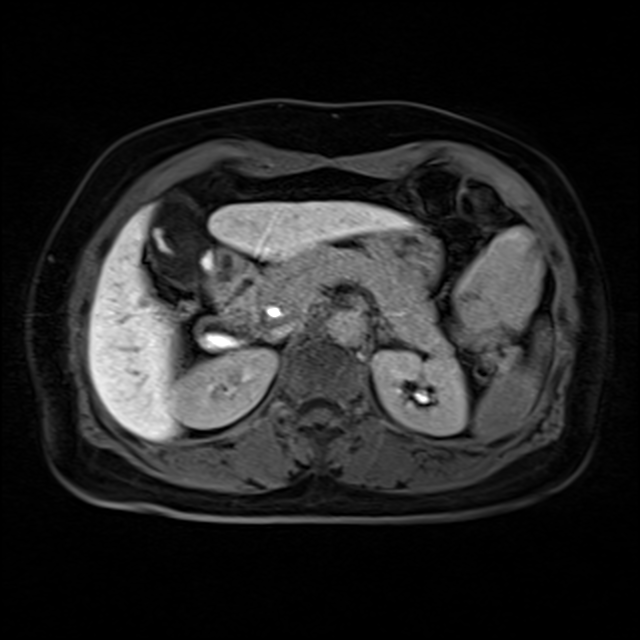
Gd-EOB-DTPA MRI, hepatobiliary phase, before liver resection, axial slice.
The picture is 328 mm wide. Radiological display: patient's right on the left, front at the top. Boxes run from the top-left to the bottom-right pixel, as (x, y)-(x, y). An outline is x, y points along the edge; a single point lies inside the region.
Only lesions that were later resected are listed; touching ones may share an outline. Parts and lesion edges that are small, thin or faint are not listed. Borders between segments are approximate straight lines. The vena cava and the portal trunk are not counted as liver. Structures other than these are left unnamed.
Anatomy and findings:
- Liver: (88, 202)-(179, 439) and (206, 200)-(423, 261)
- Spleen: (476, 372)-(541, 435)
- Right paraspinal muscle group (erector spinae): (164, 420)-(315, 485)
- Left paraspinal muscle group (erector spinae): (322, 428)-(471, 487)
No resected lesion lies on this slice.